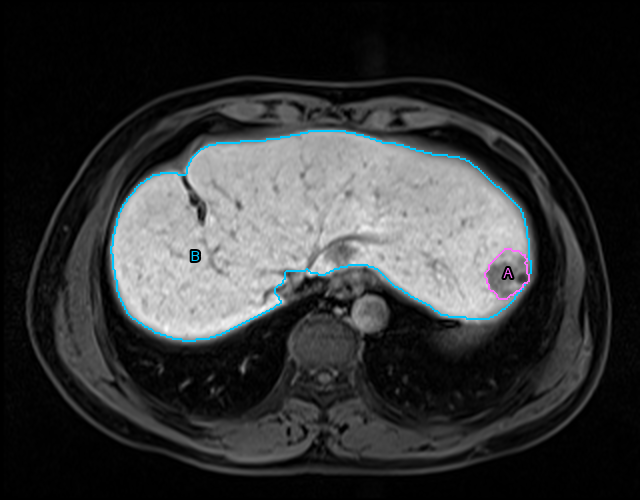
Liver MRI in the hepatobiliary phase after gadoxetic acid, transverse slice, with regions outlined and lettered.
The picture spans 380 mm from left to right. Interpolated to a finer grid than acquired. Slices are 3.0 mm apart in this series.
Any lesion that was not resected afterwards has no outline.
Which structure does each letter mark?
A: focal liver lesion (later resected)
B: liver